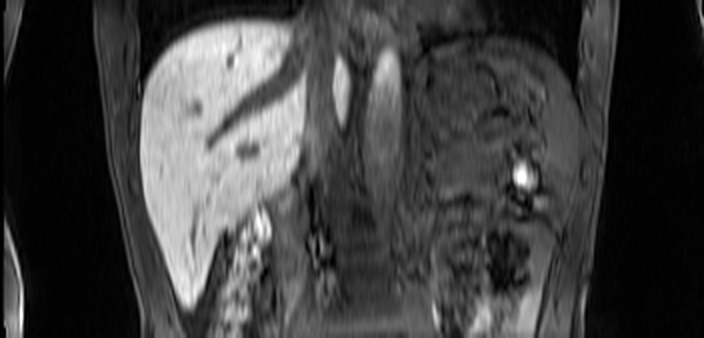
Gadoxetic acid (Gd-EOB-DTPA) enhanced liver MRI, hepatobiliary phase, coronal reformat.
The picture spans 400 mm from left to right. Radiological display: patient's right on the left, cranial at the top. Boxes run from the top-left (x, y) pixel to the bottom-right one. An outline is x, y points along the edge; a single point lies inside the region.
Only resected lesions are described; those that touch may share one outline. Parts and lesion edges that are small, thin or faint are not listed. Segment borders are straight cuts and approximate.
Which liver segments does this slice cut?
S1, S5, S6, S7 and S8.
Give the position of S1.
(332, 48) to (351, 131).
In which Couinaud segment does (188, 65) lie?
S7.
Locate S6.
(140, 148) to (273, 311).
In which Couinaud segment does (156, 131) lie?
S7.